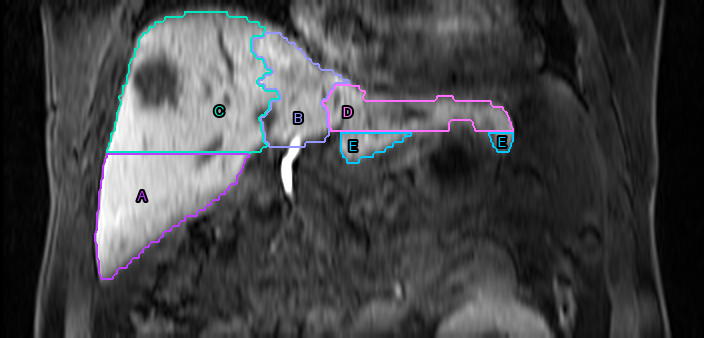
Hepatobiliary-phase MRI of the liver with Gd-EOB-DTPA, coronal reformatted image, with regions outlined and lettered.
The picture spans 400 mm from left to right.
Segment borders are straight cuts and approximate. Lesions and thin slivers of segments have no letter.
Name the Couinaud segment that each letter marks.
A: segment V
B: segment IV
C: segment VIII
D: segment II
E: segment III